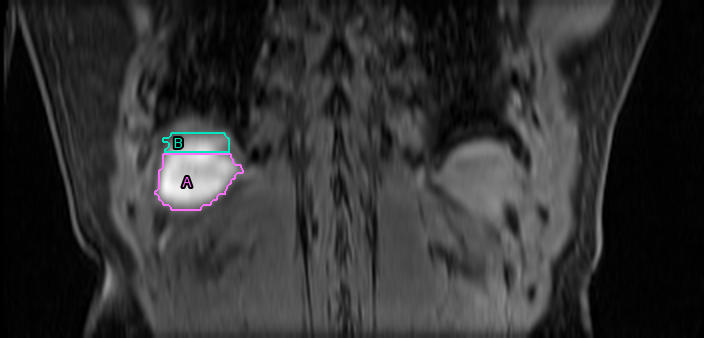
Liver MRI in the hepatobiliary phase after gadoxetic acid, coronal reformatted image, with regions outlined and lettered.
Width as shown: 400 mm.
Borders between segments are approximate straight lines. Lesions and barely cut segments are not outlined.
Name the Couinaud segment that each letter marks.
A: Couinaud segment VI
B: Couinaud segment VII